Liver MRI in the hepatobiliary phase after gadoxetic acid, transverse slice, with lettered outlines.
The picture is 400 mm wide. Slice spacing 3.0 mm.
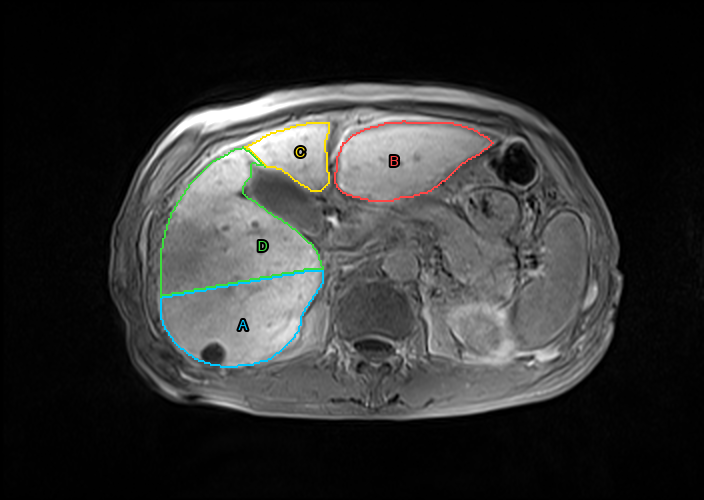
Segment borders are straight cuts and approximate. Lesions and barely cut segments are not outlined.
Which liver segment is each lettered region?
A: segment VI (right posterior section, inferior)
B: segment III (left lateral section, inferior)
C: segment IV (left medial section)
D: segment V (right anterior section, inferior)